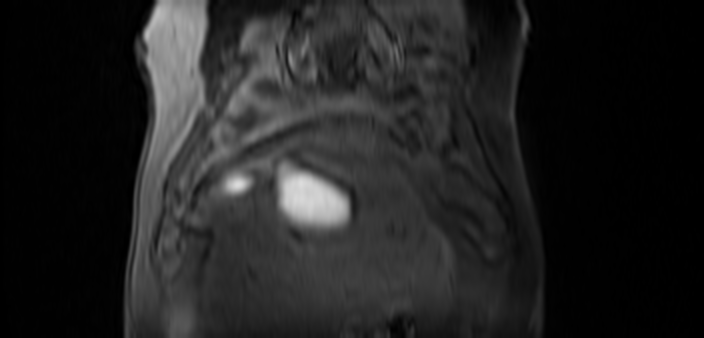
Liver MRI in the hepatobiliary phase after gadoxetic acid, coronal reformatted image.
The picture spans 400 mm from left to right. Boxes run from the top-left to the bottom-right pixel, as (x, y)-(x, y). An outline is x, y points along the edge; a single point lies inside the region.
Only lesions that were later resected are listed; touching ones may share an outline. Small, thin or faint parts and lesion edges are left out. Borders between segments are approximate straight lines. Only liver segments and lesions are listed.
Segment III: outline (275, 169) (314, 169) (319, 180) (329, 180) (331, 185) (338, 185) (351, 196) (349, 204) (353, 220) (348, 226) (333, 226) (330, 231) (289, 226) (276, 204) (278, 191) (274, 186) (278, 175). Segment IV lies at (235, 187).
No lesion that was later resected is cut by this slice.